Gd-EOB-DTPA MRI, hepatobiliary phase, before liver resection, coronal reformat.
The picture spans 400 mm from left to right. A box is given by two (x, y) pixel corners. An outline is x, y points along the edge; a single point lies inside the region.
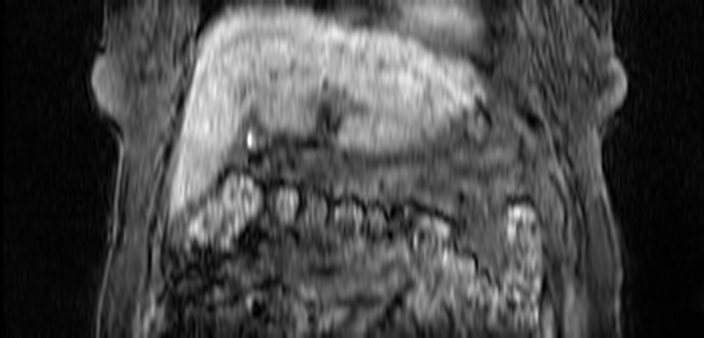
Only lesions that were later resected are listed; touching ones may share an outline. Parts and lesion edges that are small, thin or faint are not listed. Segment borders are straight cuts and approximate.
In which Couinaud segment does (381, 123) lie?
Segment III (left lateral section, inferior).
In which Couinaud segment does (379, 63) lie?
Segment II (left lateral section, superior).
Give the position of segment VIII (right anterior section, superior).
Outline (229, 15) (239, 22) (233, 33) (235, 40) (231, 43) (231, 51) (237, 54) (245, 85) (233, 96) (233, 115) (184, 115) (186, 91) (200, 43) (217, 21).
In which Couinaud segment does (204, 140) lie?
Segment V (right anterior section, inferior).
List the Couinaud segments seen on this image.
Segments II, III, IV, V and VIII.